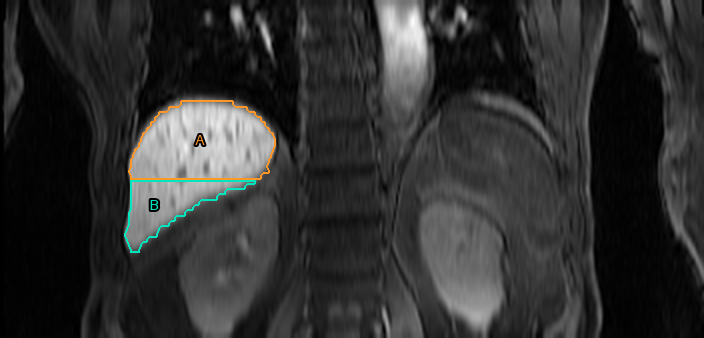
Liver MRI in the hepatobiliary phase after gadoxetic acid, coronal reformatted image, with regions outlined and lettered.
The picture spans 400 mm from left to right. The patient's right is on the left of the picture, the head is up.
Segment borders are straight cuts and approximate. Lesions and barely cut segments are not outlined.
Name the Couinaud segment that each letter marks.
A: segment VII
B: segment VI